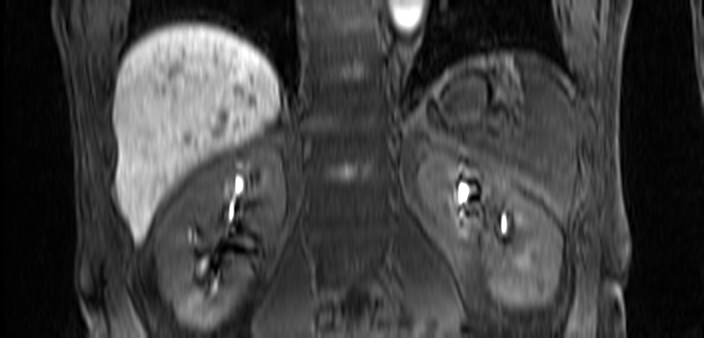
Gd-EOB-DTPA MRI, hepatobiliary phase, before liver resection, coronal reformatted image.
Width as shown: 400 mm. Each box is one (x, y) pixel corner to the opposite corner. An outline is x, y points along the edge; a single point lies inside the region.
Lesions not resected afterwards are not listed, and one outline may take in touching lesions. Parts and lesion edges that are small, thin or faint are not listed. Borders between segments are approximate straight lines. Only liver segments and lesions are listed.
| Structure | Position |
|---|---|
| segment VI | (152, 155) |
| segment VII | (188, 72) |
No resected lesion lies on this slice.